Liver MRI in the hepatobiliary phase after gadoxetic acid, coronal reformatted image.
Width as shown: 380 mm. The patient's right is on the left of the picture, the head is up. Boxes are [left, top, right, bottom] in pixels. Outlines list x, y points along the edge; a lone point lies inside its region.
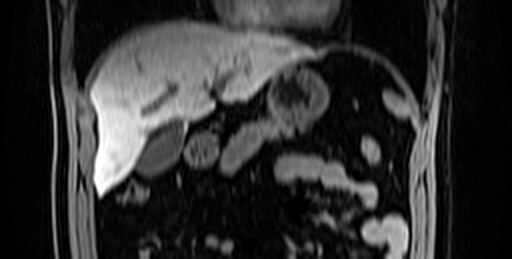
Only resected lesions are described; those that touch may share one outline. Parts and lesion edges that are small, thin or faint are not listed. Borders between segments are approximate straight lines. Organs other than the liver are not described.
Segment II lies at (259, 54). Segment III lies at (235, 90). Segment IV: (203, 53). Segment V is seen at (122, 135). Segment VIII: (136, 77).
No resected lesion lies on this slice.